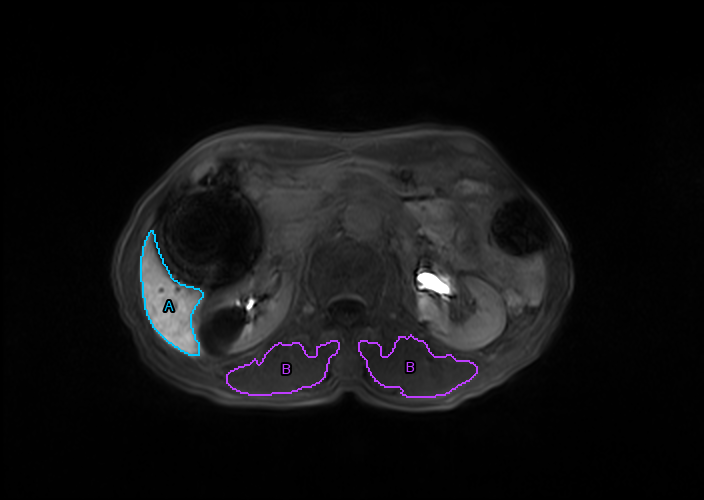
Gd-EOB-DTPA MRI, hepatobiliary phase, before liver resection, axial slice, with regions outlined and lettered.
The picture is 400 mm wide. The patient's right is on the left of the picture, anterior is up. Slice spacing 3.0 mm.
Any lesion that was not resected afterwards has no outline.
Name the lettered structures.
A: liver
B: back muscle group (paraspinal)